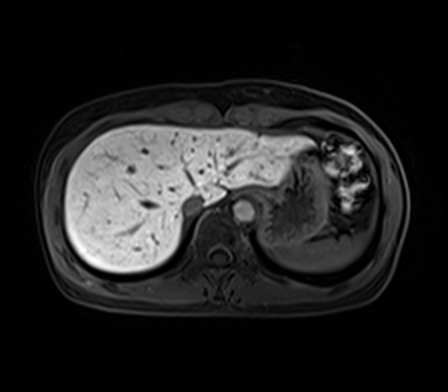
Gadoxetic acid (Gd-EOB-DTPA) enhanced liver MRI, hepatobiliary phase, axial image.
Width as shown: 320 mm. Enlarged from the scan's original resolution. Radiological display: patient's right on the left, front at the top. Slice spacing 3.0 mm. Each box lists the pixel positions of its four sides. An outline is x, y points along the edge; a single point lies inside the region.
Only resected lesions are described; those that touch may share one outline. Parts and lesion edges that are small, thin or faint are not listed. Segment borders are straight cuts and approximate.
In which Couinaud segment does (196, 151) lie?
Segment IV.
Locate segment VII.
Outline (66, 192) (146, 204) (181, 206) (179, 241) (171, 255) (147, 269) (110, 271) (96, 267) (78, 253) (68, 235).
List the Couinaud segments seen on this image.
Segments I, II, IV, VII and VIII.
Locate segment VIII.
Outline (128, 126) (139, 126) (145, 130) (153, 141) (183, 168) (193, 182) (197, 188) (195, 193) (181, 205) (146, 203) (66, 191) (68, 176) (80, 154) (102, 134).
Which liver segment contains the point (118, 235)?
Segment VII.
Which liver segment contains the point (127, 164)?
Segment VIII.